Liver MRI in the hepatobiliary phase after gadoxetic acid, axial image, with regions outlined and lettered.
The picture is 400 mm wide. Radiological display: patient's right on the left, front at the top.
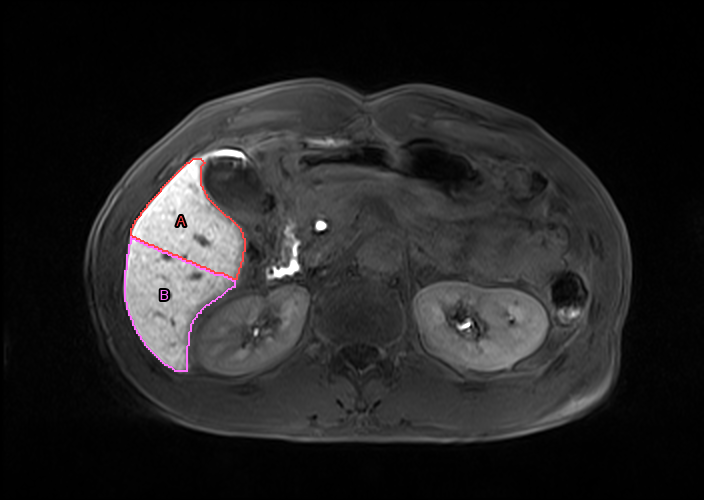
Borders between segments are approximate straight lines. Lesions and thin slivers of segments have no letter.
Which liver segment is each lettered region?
A: Couinaud segment V
B: Couinaud segment VI